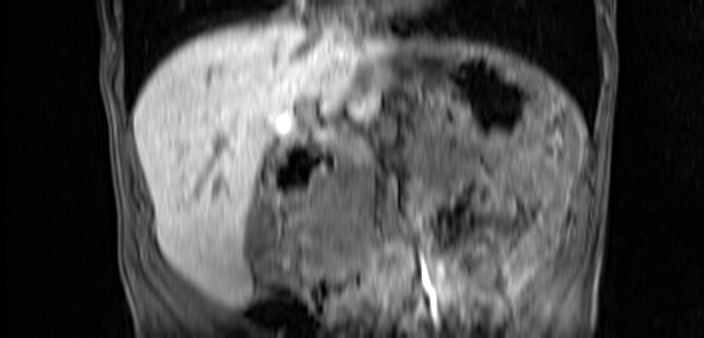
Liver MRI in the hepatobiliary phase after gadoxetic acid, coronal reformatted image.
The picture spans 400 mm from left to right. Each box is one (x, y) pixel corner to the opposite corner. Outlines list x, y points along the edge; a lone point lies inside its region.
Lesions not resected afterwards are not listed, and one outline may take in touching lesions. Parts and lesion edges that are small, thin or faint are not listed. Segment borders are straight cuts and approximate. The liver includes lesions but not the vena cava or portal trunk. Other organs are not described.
The liver lies at outline 223,21 292,21 307,42 320,42 325,32 347,42 392,42 387,61 397,70 383,80 393,93 379,96 373,120 354,120 343,99 336,115 315,110 302,126 283,126 265,138 243,228 253,286 246,305 205,295 160,252 156,207 132,130 134,101 160,59. The spleen is seen at outline 567,121 574,121 579,133 577,138 576,168 562,167 562,154 560,151 560,149 564,146 562,141 562,128 566,125.
No lesion that was later resected is cut by this slice.